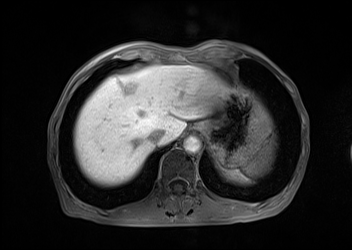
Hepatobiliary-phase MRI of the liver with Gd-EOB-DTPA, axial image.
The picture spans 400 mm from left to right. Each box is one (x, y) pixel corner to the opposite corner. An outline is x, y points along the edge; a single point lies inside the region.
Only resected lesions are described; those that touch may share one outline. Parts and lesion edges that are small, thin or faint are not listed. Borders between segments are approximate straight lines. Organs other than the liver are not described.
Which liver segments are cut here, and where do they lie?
Segment I lies at (172, 127). Segment II lies at (195, 90). Segment IV is seen at (151, 89). Segment VII: (112, 169). Segment VIII: (109, 120). Lesion: (124, 82) to (138, 94), in segment IV, longest diameter 18 mm here, hypointense to the surrounding liver.